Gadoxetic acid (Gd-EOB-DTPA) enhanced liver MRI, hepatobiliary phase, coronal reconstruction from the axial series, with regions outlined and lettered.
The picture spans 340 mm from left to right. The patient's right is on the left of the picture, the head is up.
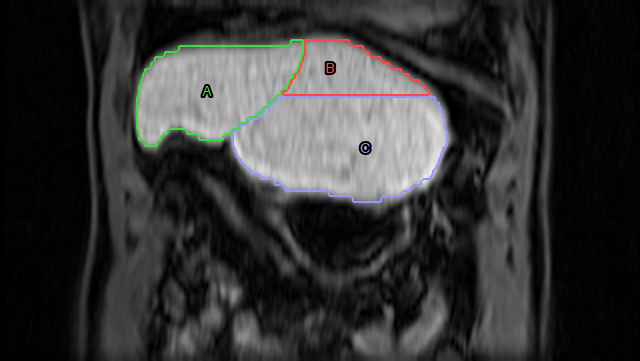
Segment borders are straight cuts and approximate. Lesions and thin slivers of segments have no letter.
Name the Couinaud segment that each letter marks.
A: segment IV (left medial section)
B: segment II (left lateral section, superior)
C: segment III (left lateral section, inferior)